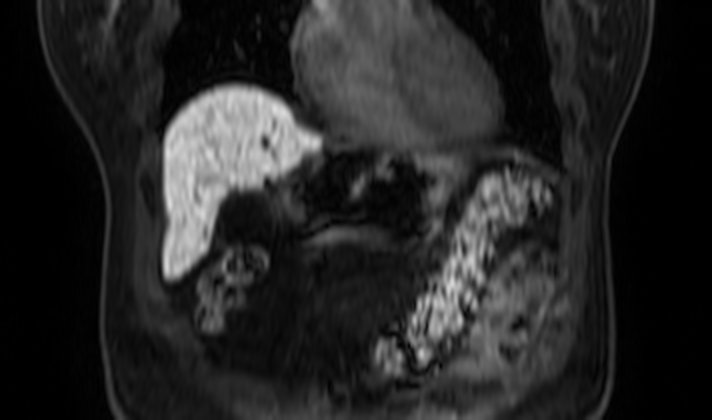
Liver MRI in the hepatobiliary phase after gadoxetic acid, coronal reconstruction from the axial series.
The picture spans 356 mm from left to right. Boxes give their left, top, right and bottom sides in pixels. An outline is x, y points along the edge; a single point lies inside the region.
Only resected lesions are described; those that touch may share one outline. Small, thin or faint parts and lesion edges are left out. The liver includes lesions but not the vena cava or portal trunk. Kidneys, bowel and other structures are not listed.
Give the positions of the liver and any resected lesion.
The liver occupies outline (219, 88) (256, 88) (274, 96) (289, 109) (293, 122) (319, 142) (282, 175) (265, 179) (260, 187) (250, 191) (229, 191) (223, 195) (203, 254) (180, 275) (169, 279) (164, 274) (168, 234) (164, 198) (166, 133) (193, 100).